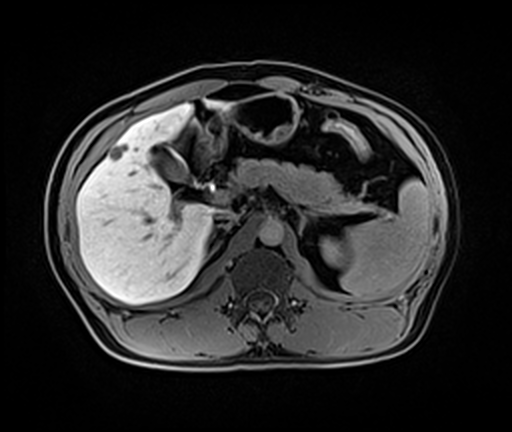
Preoperative liver MRI, hepatobiliary phase (gadoxetate), transverse slice.
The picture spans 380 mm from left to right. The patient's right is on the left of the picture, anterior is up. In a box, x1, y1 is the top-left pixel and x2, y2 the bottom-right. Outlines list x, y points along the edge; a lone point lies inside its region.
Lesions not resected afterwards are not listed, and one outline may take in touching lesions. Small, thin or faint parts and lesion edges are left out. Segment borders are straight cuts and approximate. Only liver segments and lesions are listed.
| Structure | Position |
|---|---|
| segment III | x1=206 y1=100 x2=229 y2=109 |
| segment IV | outline 180,104 189,104 191,113 181,129 171,139 154,143 150,147 128,131 140,120 145,120 154,114 161,114 |
| segment V | x1=76 y1=132 x2=171 y2=223 and x1=182 y1=204 x2=211 y2=217 |
| segment VI | x1=78 y1=218 x2=211 y2=303 |
| hepatic lesion | x1=110 y1=144 x2=127 y2=161; located in segment V; measuring 17 mm on this slice; darker than the surrounding parenchyma |